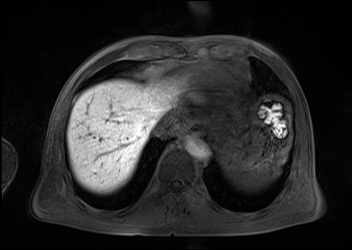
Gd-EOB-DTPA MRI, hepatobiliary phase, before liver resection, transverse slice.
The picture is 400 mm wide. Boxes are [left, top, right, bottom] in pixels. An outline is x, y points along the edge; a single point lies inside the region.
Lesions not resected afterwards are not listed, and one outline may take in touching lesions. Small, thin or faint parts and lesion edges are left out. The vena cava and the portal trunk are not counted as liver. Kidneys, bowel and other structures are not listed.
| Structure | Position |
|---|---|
| liver | outline 192,75 223,77 228,82 229,101 216,116 190,117 183,113 177,100 176,104 163,112 150,129 139,151 133,173 126,182 111,191 98,192 85,187 78,180 68,154 67,125 76,101 88,87 107,81 125,81 144,87 163,80 173,80 178,84 179,93 |
| spleen | [237, 165, 268, 187] |
| liver lesion | [178, 75, 229, 117]; longest diameter 63 mm here; darker than the surrounding parenchyma |